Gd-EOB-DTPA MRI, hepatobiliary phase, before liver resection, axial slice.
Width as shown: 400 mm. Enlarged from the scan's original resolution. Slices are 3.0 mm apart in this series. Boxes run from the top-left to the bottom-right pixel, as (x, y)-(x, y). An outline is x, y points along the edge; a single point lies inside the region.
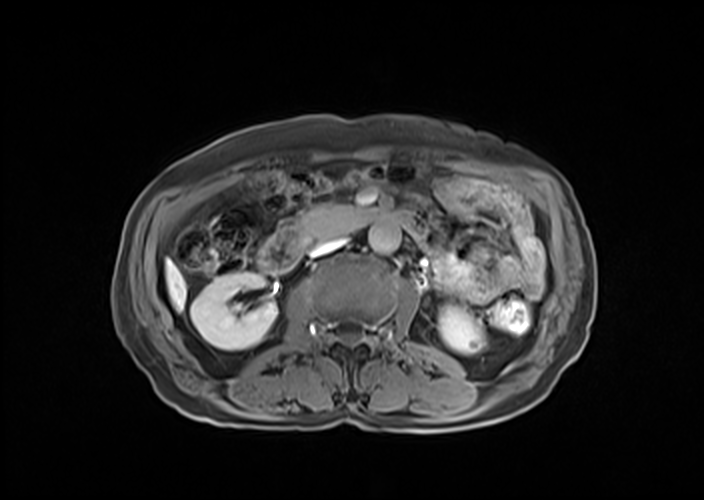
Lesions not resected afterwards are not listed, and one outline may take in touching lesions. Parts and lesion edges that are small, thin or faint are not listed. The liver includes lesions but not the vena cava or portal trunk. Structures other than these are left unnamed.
The liver is seen at (166, 258)-(185, 311). The right paraspinal muscle group occupies (228, 358)-(343, 411). The left paraspinal muscle group lies at (360, 360)-(475, 415).
No resected lesion lies on this slice.